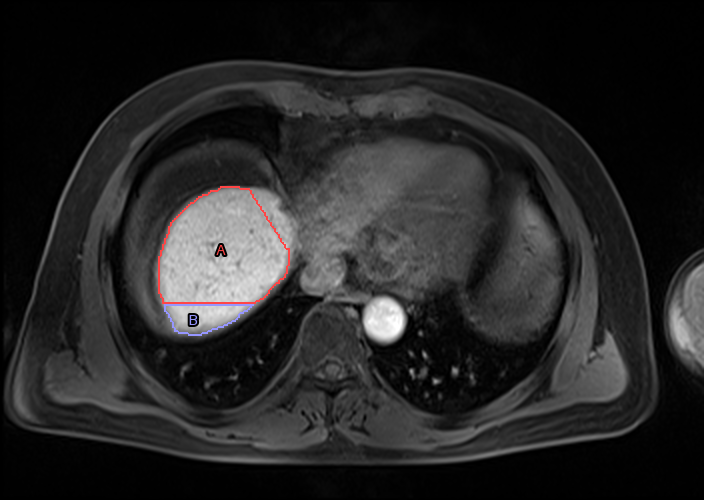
Preoperative liver MRI, hepatobiliary phase (gadoxetate), axial slice, with regions outlined and lettered.
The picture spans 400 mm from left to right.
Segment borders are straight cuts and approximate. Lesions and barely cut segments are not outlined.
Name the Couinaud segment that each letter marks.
A: segment VIII
B: segment VII